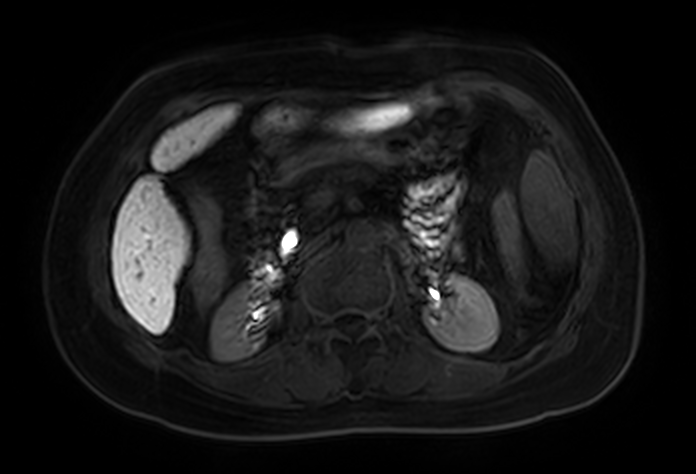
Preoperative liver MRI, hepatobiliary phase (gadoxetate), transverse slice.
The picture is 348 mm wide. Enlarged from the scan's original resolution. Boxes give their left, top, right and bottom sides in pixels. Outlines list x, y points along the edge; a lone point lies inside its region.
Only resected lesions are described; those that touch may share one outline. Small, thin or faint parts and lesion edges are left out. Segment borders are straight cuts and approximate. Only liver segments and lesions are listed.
Segment III is seen at outline (378, 104) (409, 104) (413, 108) (413, 115) (399, 125) (365, 133) (338, 131) (332, 125) (338, 116) (373, 108). Segment IV: outline (224, 104) (237, 104) (241, 113) (209, 145) (202, 147) (185, 163) (178, 163) (169, 169) (156, 169) (152, 165) (156, 144) (170, 130). Segment V occupies outline (146, 174) (153, 174) (163, 184) (165, 197) (187, 226) (189, 255) (185, 259) (114, 257) (120, 210) (128, 192). Segment VI is seen at outline (114, 258) (183, 260) (173, 282) (171, 317) (161, 331) (150, 331) (126, 309) (114, 281).
No lesion that was later resected is cut by this slice.